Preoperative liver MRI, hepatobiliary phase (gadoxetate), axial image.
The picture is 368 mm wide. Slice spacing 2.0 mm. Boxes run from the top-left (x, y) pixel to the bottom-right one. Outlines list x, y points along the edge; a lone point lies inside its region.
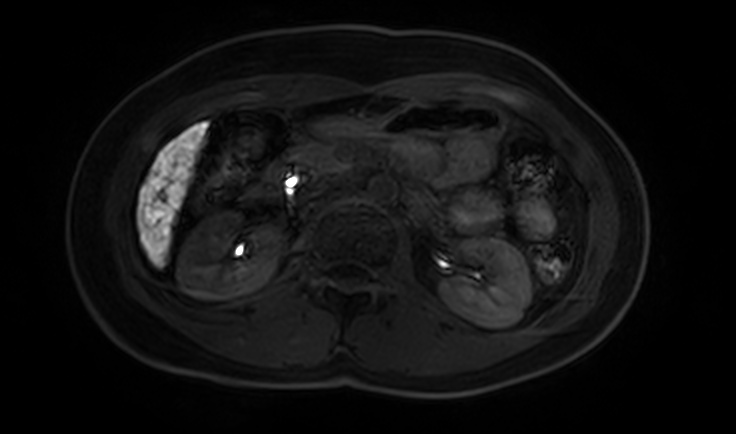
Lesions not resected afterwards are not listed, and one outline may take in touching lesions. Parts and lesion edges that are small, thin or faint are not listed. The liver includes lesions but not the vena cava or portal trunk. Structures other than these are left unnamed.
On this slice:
- Liver: outline 204,124 209,125 197,150 189,187 177,210 171,241 165,250 163,267 160,267 144,253 140,245 140,194 154,156 178,136
- Right paraspinal muscle group (erector spinae): outline 290,286 297,286 302,294 311,294 314,308 327,310 339,320 329,355 317,363 248,361 206,343 190,329 192,322 227,328 251,320
- Left paraspinal muscle group (erector spinae): outline 402,298 409,298 456,330 497,346 497,357 435,375 398,373 366,363 358,355 358,348 348,341 352,320 364,314 381,314
This slice passes through no resected lesion.